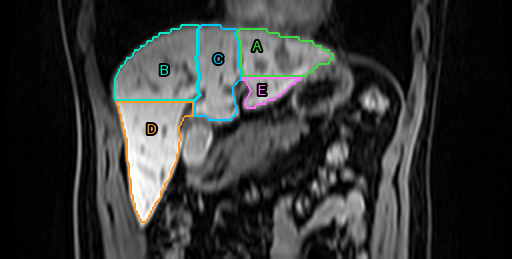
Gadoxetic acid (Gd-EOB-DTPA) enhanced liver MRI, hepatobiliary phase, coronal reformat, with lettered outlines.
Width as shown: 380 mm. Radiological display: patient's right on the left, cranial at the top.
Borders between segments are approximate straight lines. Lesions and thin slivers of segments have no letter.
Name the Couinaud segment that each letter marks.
A: segment II
B: segment VIII
C: segment IV
D: segment V
E: segment III